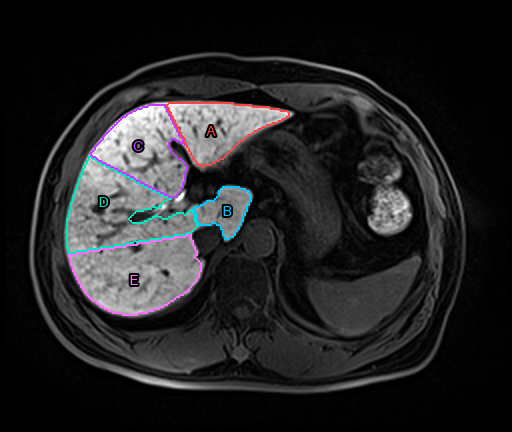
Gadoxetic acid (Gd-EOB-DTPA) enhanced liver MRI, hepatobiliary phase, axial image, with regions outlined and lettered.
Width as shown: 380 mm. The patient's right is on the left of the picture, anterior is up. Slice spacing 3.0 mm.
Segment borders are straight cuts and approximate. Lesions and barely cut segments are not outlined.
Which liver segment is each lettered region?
A: segment III (left lateral section, inferior)
B: segment I (caudate lobe)
C: segment IV (left medial section)
D: segment VIII (right anterior section, superior)
E: segment VII (right posterior section, superior)